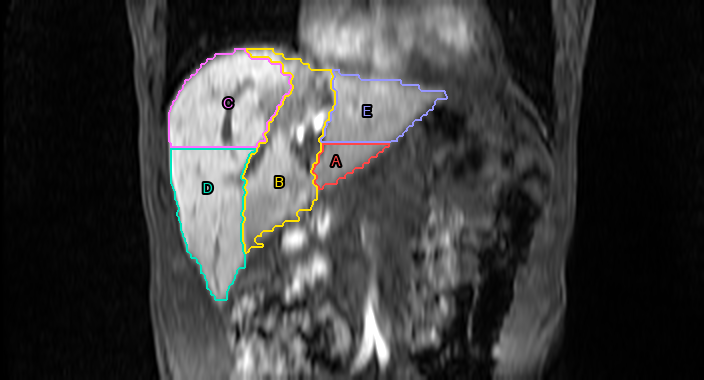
Gd-EOB-DTPA MRI, hepatobiliary phase, before liver resection, coronal reconstruction from the axial series, with regions outlined and lettered.
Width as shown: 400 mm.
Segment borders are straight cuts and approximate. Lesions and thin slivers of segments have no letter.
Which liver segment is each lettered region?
A: segment 3
B: segment 4
C: segment 8
D: segment 5
E: segment 2